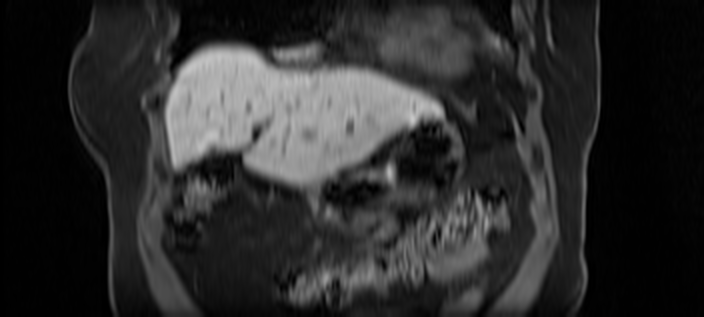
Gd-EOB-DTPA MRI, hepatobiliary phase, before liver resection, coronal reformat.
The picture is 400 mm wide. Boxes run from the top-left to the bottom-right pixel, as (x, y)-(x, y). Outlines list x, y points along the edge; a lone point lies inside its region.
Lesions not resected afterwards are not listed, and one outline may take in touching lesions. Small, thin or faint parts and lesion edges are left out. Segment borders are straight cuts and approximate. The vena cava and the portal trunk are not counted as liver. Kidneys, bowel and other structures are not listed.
Liver: outline (202, 48) (251, 48) (271, 69) (290, 69) (293, 74) (372, 69) (436, 100) (443, 114) (419, 115) (410, 126) (385, 136) (358, 163) (343, 163) (308, 184) (291, 184) (288, 179) (275, 179) (272, 173) (251, 168) (246, 162) (246, 147) (211, 147) (201, 157) (173, 163) (166, 125) (168, 96) (184, 64).
This slice passes through no resected lesion.